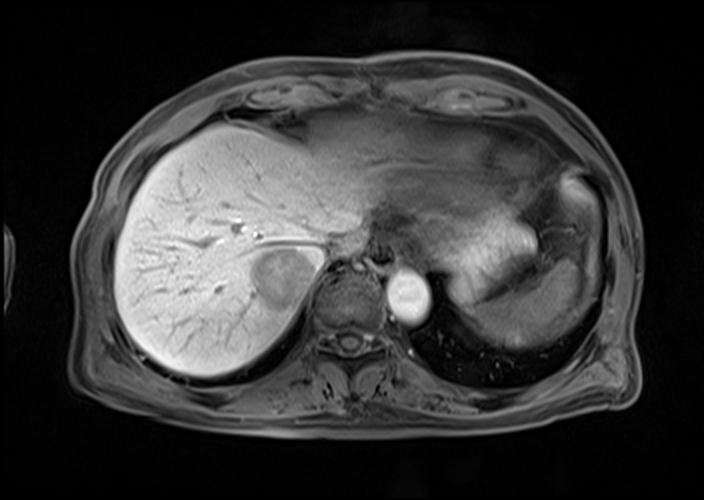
Liver MRI in the hepatobiliary phase after gadoxetic acid, transverse slice.
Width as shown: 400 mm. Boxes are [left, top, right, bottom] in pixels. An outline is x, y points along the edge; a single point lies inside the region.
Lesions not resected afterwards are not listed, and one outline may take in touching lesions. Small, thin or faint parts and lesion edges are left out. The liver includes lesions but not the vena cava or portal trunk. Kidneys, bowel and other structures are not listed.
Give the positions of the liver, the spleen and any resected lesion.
Liver: [110, 124, 373, 375] and [452, 216, 537, 305]. Spleen: outline 562,260 573,262 579,270 579,285 565,313 523,343 500,341 482,327 480,314 488,306 496,302 513,302 535,292 544,283 548,272. Focal liver lesion: [250, 248, 313, 311], 38 mm across on this slice, hypointense relative to the liver.